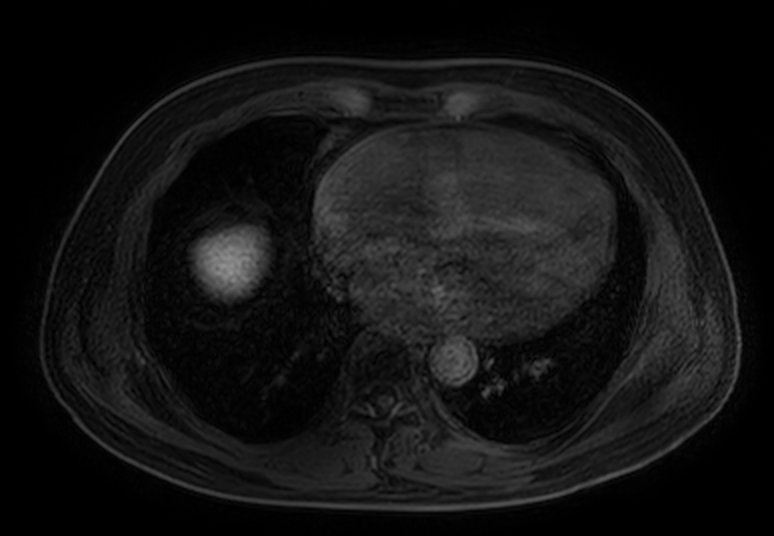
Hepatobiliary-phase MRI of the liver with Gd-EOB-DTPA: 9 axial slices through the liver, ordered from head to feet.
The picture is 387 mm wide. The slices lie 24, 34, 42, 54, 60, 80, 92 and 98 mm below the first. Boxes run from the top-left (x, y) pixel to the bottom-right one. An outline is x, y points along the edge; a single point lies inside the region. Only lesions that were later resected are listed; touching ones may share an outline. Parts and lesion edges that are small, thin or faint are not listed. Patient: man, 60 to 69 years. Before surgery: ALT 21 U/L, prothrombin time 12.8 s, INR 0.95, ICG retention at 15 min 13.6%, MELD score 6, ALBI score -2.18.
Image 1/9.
Seen here: the liver.
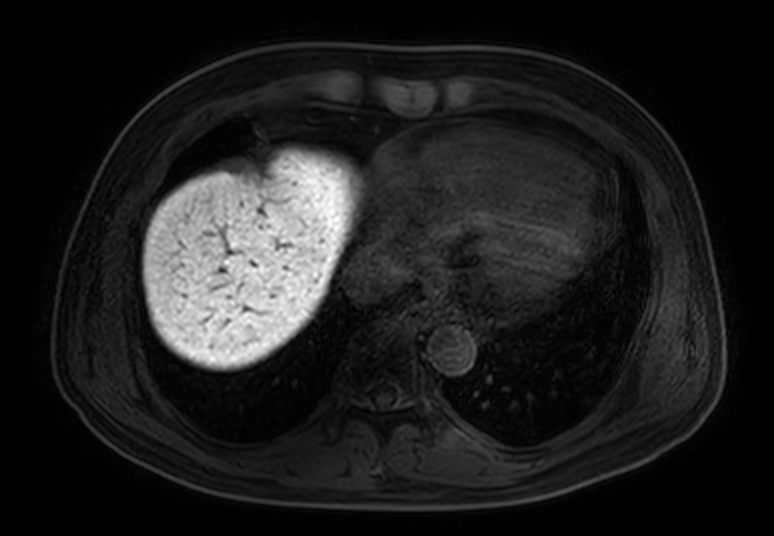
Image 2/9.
Seen here: the liver.
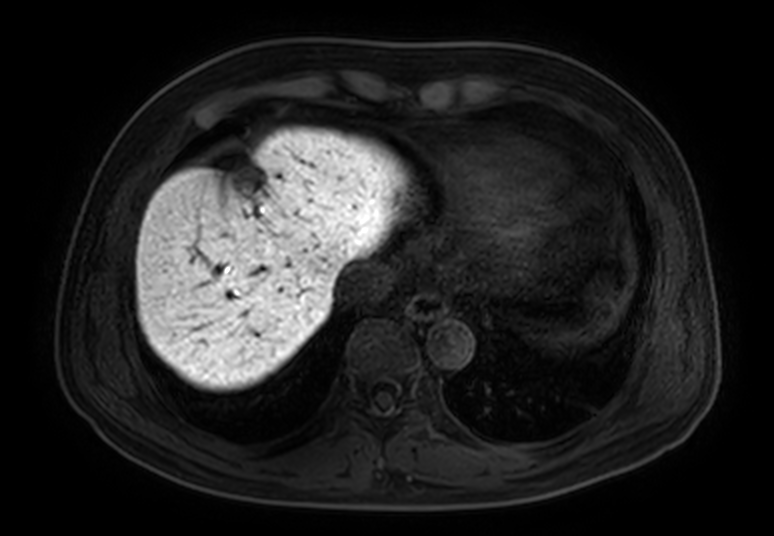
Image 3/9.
Seen here: the liver.
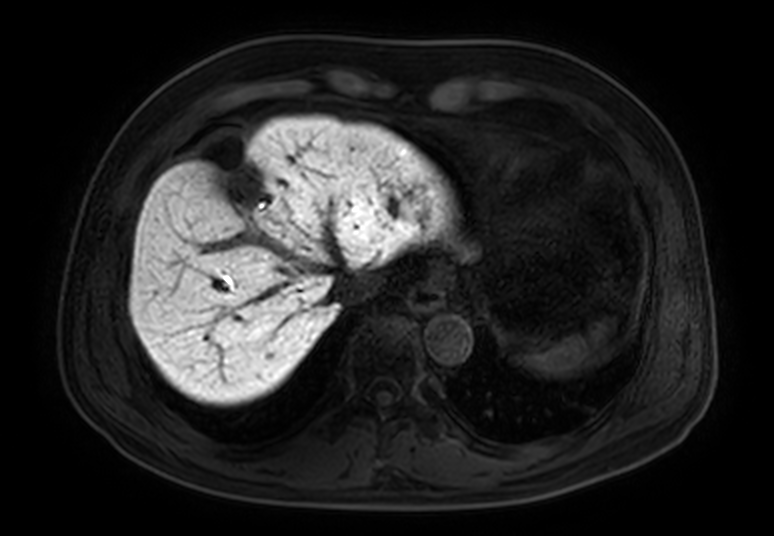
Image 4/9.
Seen here: the liver. Focal liver lesion at (378, 178) to (435, 225), 30 mm across on this slice.
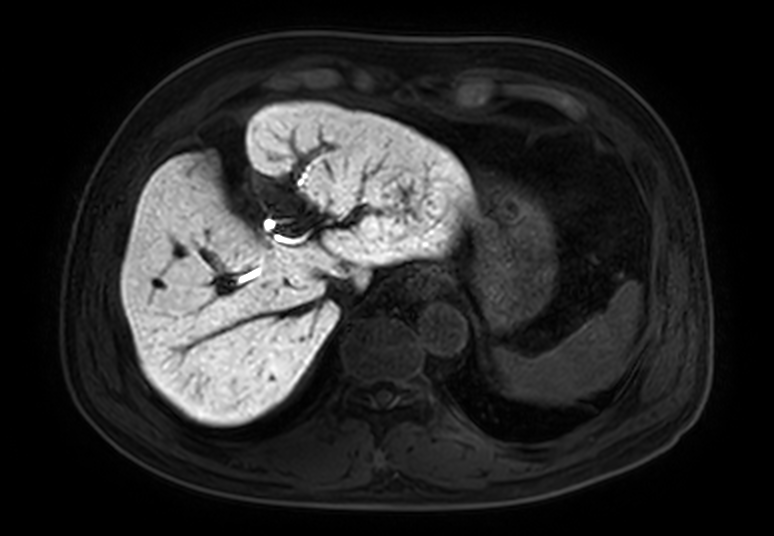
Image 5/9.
Seen here: the liver. Focal liver lesion at (376, 170) to (447, 239), longest diameter 39 mm here.
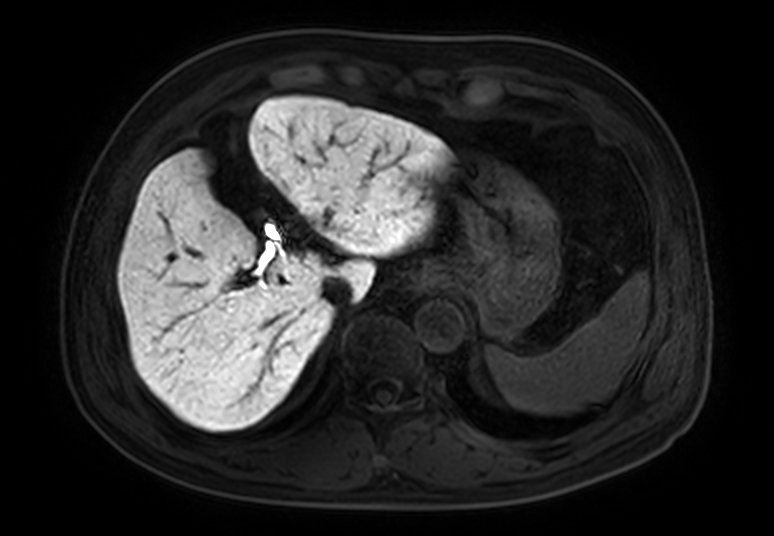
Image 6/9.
Seen here: the liver.
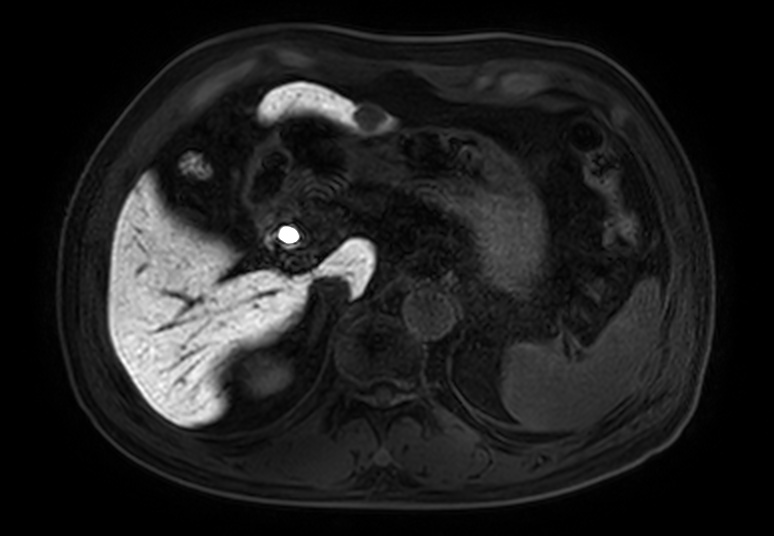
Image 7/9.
Seen here: the liver.
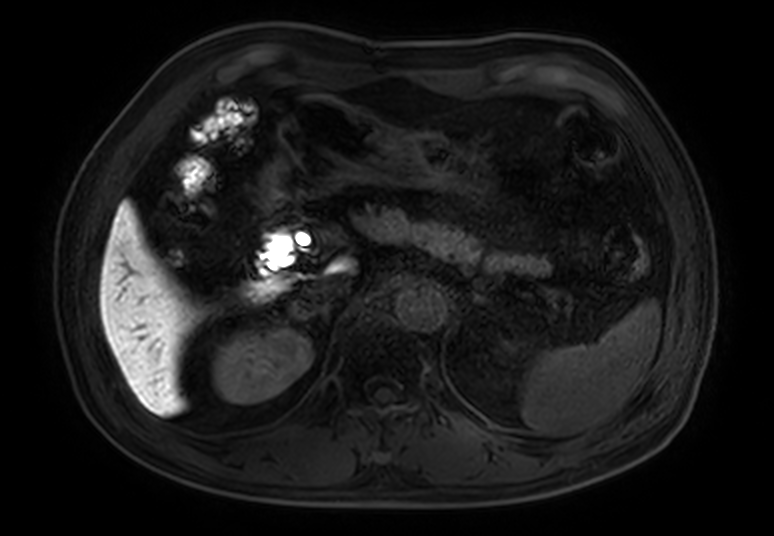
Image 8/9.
Seen here: the liver.
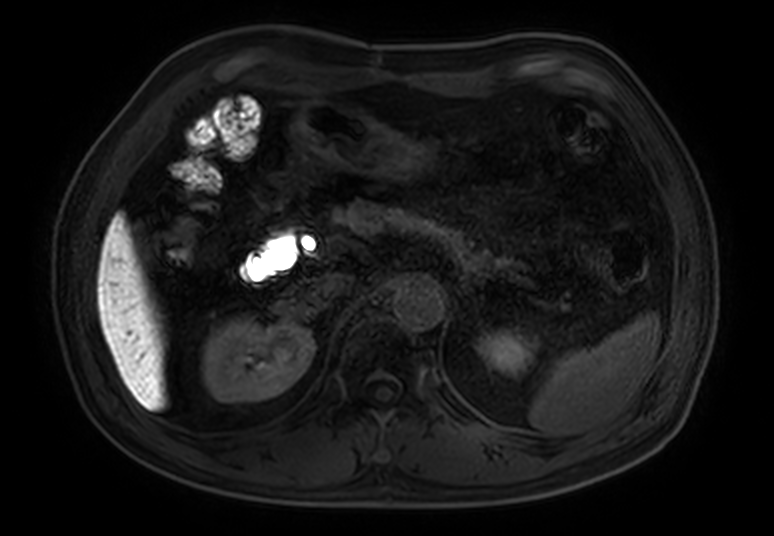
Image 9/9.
Seen here: the liver.
Impression: focal liver lesion, up to 40 mm across; later resected. Pathology after resection: hepatocellular carcinoma with intrahepatic cholangiocarcinoma. Pathology of the surrounding liver: hepatitis.
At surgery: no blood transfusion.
Outcome: no grade B/C post-hepatectomy liver failure.